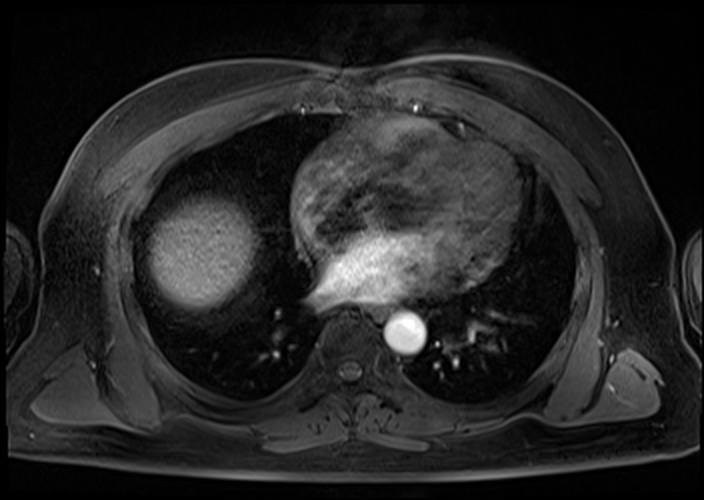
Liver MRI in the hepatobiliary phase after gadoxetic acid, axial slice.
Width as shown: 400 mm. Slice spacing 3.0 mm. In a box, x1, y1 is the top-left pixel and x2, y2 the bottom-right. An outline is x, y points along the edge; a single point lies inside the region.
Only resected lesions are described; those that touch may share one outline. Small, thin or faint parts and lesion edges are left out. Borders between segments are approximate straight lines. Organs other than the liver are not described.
Segment VIII occupies x1=158 y1=210 x2=243 y2=297.
This slice passes through no resected lesion.